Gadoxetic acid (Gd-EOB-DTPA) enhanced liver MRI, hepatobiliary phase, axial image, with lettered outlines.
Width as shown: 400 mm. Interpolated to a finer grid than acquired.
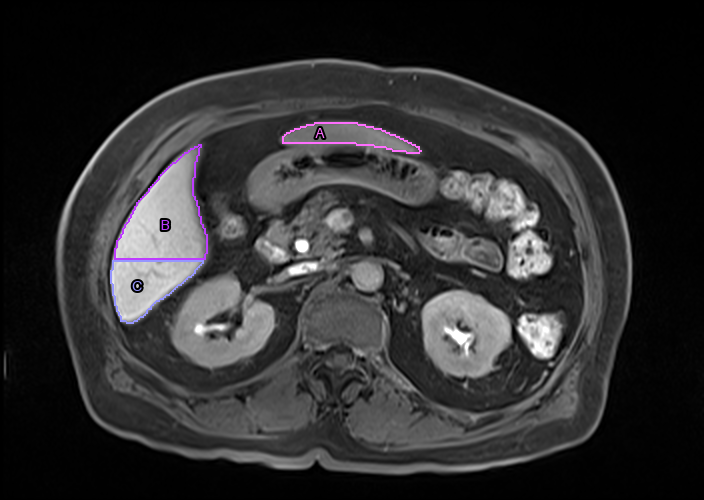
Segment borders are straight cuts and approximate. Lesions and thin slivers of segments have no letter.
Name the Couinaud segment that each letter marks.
A: segment III
B: segment V
C: segment VI